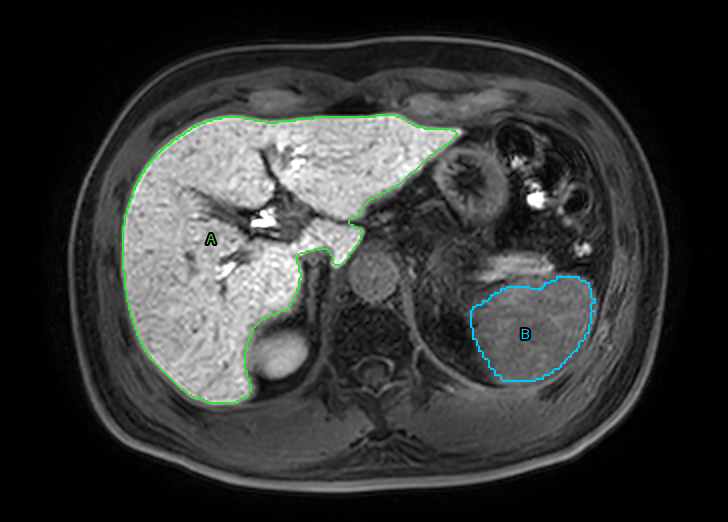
Preoperative liver MRI, hepatobiliary phase (gadoxetate), axial slice, with lettered outlines.
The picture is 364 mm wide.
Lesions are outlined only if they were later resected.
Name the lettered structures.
A: liver
B: spleen